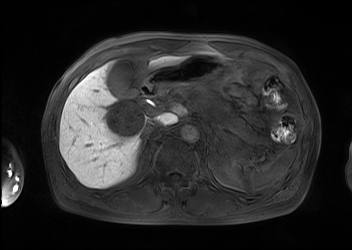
Liver MRI in the hepatobiliary phase after gadoxetic acid, axial image.
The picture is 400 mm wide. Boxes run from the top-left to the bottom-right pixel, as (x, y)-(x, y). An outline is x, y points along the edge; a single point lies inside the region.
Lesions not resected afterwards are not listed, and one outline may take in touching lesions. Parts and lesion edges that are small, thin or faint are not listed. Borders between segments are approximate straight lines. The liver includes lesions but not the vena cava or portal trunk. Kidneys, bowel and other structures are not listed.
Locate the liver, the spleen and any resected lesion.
Liver: box (60, 66)-(146, 187) and box (150, 56)-(184, 65) and outline (178, 104) (180, 104) (182, 106) (183, 106) (187, 111) (182, 116) (180, 116) (176, 112) (175, 112) (174, 113) (177, 116) (177, 120) (175, 122) (169, 124) (164, 124) (159, 121) (158, 119) (157, 119) (157, 117) (161, 114) (167, 113) (168, 112) (174, 113) (175, 112) (173, 110) (173, 107). The spleen occupies outline (288, 150) (294, 151) (295, 153) (291, 158) (290, 164) (284, 170) (282, 175) (274, 181) (269, 181) (268, 183) (257, 185) (256, 187) (252, 187) (251, 173) (263, 172) (264, 170) (270, 168). The focal liver lesion occupies (106, 103)-(144, 136), lying in segment 5, 45 mm across on this slice, hypointense relative to the liver.